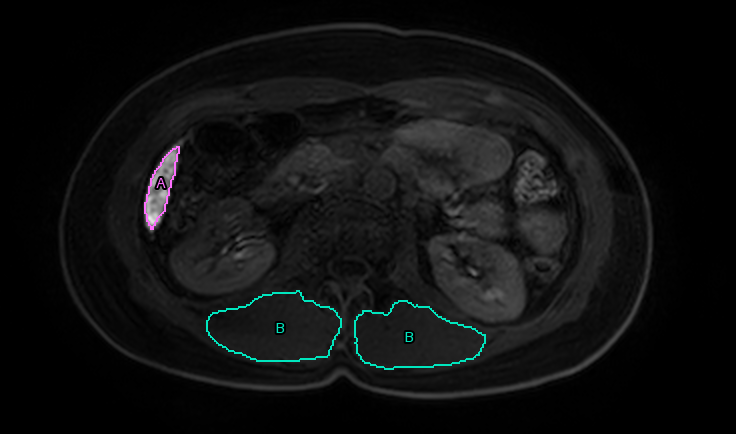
Liver MRI in the hepatobiliary phase after gadoxetic acid, axial slice, with lettered outlines.
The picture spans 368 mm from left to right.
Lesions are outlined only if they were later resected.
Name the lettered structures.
A: liver
B: paraspinal muscle group